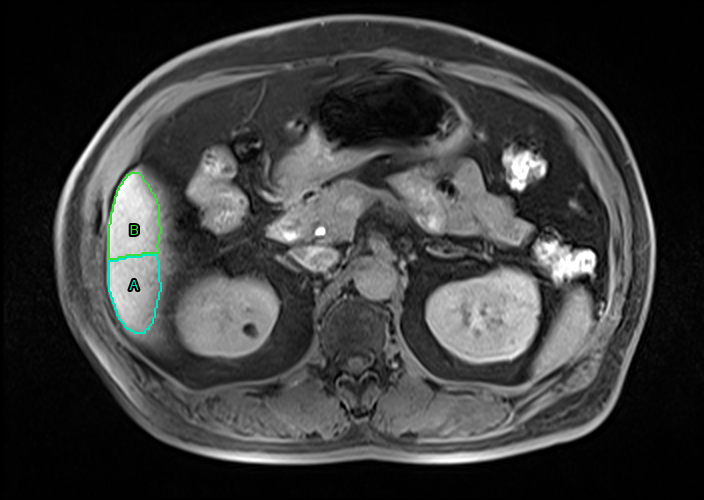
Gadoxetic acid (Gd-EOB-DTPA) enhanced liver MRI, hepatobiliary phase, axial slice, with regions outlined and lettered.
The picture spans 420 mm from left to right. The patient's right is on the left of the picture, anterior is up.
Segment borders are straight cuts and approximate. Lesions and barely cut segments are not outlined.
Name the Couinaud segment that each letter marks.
A: Couinaud segment VI
B: Couinaud segment V